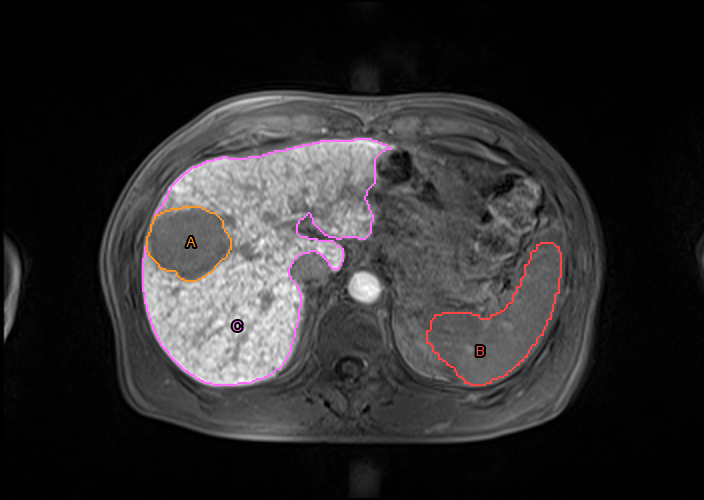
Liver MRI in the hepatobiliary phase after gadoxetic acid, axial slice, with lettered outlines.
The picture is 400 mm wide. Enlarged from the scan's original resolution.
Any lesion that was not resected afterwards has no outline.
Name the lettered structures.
A: focal liver lesion (later resected)
B: spleen
C: liver